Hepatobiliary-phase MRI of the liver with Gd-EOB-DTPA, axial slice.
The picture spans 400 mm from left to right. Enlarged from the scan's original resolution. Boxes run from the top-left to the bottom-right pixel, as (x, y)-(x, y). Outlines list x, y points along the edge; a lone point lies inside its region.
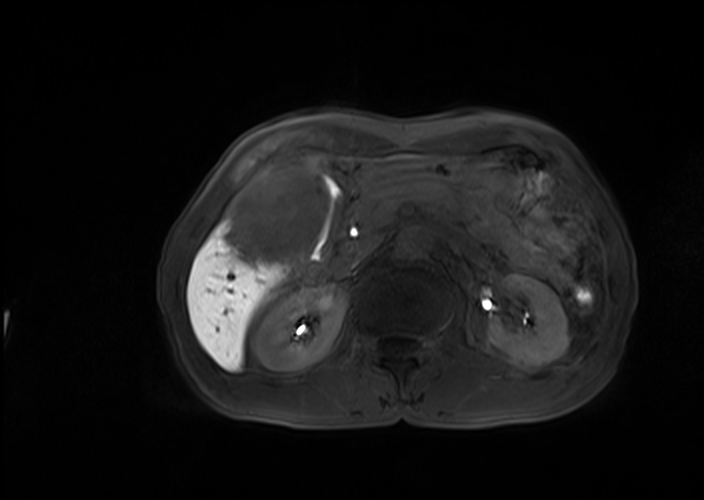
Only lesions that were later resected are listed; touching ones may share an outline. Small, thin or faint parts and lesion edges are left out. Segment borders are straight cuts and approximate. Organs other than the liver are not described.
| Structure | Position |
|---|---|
| segment 4 | outline (284, 158) (299, 158) (315, 164) (335, 180) (341, 196) (337, 227) (270, 169) (274, 162) |
| segment 5 | outline (266, 168) (335, 226) (331, 247) (313, 265) (266, 283) (259, 297) (192, 317) (188, 311) (188, 272) (194, 258) (226, 217) (230, 204) |
| segment 6 | outline (256, 298) (259, 299) (245, 322) (239, 363) (235, 369) (228, 369) (204, 345) (192, 318) |
| liver lesion | outline (288, 162) (313, 166) (331, 190) (331, 211) (307, 261) (299, 265) (260, 265) (228, 247) (224, 234) (244, 192) (272, 168); lying in segment 5, extending into segment 4; 68 mm across on this slice; darker than the surrounding parenchyma |